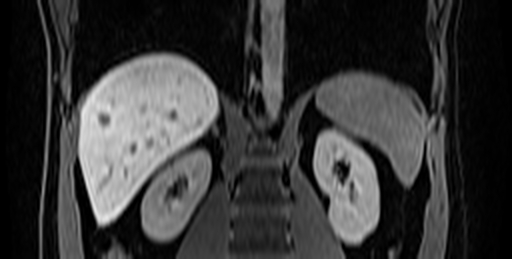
Preoperative liver MRI, hepatobiliary phase (gadoxetate), coronal reconstruction from the axial series.
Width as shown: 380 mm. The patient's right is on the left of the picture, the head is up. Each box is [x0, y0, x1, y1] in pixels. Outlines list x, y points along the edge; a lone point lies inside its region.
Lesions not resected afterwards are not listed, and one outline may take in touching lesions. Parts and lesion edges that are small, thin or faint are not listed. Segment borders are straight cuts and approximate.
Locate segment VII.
Outline 154,53 185,57 187,61 197,65 217,94 217,112 82,112 88,94 107,73 116,69 118,65 124,65 126,61 134,61 136,57 152,57.
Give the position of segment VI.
Outline 82,113 214,113 215,116 194,141 170,153 147,175 116,218 112,218 104,226 99,226 92,209 80,160.
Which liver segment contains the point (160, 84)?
Segment VII.
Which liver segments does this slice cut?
Segments VI and VII.
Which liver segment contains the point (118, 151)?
Segment VI.
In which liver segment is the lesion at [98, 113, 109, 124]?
Segment VI.
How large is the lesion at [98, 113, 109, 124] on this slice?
About 11 mm.